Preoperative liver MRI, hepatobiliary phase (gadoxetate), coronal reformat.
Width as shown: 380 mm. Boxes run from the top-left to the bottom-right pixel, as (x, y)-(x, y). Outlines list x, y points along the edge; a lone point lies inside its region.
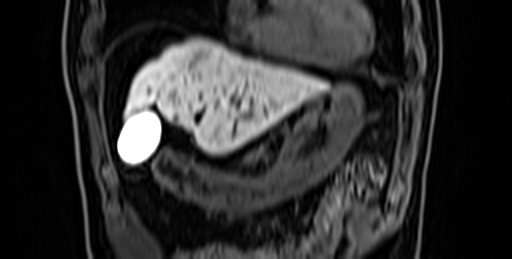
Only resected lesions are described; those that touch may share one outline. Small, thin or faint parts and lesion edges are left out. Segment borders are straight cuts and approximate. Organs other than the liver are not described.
S2 lies at outline (229, 52) (237, 53) (239, 57) (245, 57) (247, 61) (267, 61) (269, 65) (289, 65) (291, 69) (299, 69) (301, 73) (318, 77) (325, 82) (325, 87) (217, 88) (220, 69) (224, 67). S3 is seen at outline (218, 89) (319, 91) (303, 100) (301, 104) (297, 104) (295, 108) (291, 108) (289, 112) (285, 112) (262, 133) (250, 137) (236, 149) (230, 149) (228, 153) (209, 153) (198, 144) (194, 126) (200, 124) (206, 106) (210, 104). S4 occupies outline (193, 36) (214, 40) (229, 51) (219, 69) (217, 91) (209, 104) (195, 114) (193, 128) (184, 128) (176, 120) (164, 116) (154, 100) (148, 104) (148, 86) (154, 61) (158, 61) (170, 45) (182, 45). S5 lies at outline (134, 81) (149, 81) (147, 104) (143, 104) (141, 108) (133, 108) (131, 112) (128, 112) (126, 106). S8 is seen at outline (152, 61) (153, 61) (153, 67) (151, 69) (151, 79) (150, 80) (134, 80) (134, 78) (138, 75) (140, 69) (142, 69) (144, 65) (150, 65). Hepatic lesion: outline (182, 49) (207, 49) (209, 55) (206, 60) (198, 60) (196, 64) (191, 64) (190, 53) (183, 52), lying in S4, longest diameter 20 mm here, hypointense to the surrounding liver.